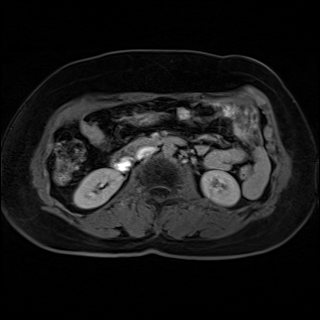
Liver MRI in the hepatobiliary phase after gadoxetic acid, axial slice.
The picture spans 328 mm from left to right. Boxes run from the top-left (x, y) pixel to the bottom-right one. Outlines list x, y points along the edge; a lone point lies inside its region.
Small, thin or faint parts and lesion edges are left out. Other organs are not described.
{"right paraspinal muscle group": "(80, 203) to (151, 236)", "left paraspinal muscle group": "(159, 207) to (238, 238)"}